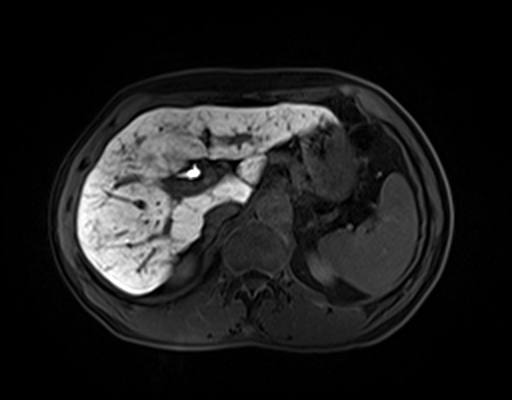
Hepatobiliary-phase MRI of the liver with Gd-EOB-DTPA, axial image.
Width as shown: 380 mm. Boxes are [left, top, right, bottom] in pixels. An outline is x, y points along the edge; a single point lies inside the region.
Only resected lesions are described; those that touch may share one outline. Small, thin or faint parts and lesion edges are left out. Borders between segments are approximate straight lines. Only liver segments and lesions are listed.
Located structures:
- S1: outline 252,156 261,156 263,163 257,181 251,184 251,191 247,199 245,201 230,199 221,203 214,203 212,190 226,178 237,176 240,162
- S3: [206, 104, 333, 159]
- S4: outline 198,106 205,106 207,124 199,134 199,139 207,150 207,155 201,157 178,159 151,131 134,121 138,116 160,108 189,110
- S5: outline 132,122 151,132 179,160 179,165 159,180 159,187 169,199 179,204 184,198 209,192 213,200 213,205 209,209 80,209 82,190 88,174 96,167 110,140
- S6: [78, 210, 203, 293]
No lesion that was later resected is cut by this slice.